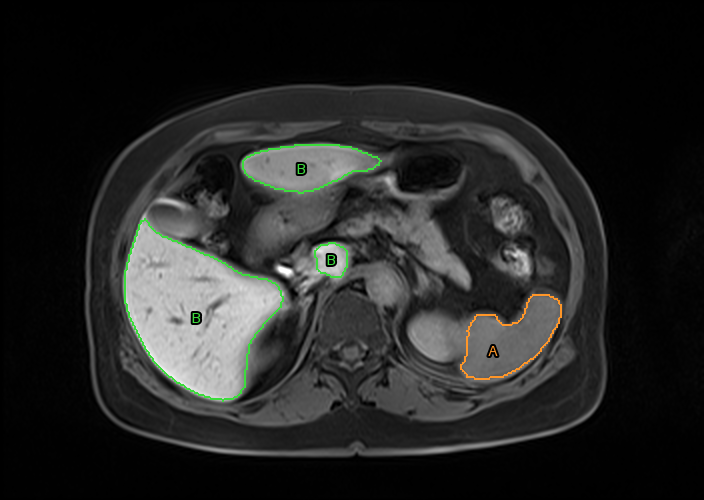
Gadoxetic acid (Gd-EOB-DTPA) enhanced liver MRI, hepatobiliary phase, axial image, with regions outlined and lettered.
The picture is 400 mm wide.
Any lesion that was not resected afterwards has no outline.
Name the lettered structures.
A: spleen
B: liver